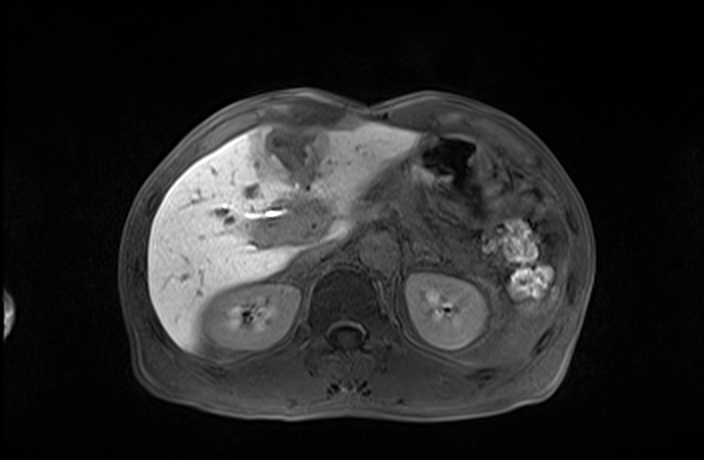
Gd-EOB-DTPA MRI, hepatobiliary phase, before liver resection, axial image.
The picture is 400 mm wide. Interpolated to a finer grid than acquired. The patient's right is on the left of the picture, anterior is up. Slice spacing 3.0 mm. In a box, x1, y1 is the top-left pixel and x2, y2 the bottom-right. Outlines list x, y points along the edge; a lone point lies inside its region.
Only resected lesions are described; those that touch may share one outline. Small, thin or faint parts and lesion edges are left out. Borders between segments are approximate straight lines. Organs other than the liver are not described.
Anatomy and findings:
- Segment I: outline 336,218 345,218 351,222 351,231 347,237 337,243 320,243 309,249 300,249 304,242 322,233 322,226 333,222
- Segment III: outline 364,122 383,122 392,128 415,132 423,139 359,192 347,217 336,217 318,227 306,132 312,128 353,130
- Segment IV: outline 252,128 307,128 307,159 317,229 297,240 299,249 288,247 216,151
- Segment V: outline 214,150 225,160 287,247 297,250 295,257 289,261 146,261 150,228 158,204 190,166
- Segment VI: outline 200,260 271,260 285,262 285,267 261,281 228,287 212,295 197,314 197,349 184,351 156,317 148,291 148,262
- Liver lesion: outline 272,128 307,128 311,130 315,136 311,163 299,171 284,169 276,156 264,149 266,132; located in segment IV; measuring 31 mm on this slice; hypointense to the surrounding liver